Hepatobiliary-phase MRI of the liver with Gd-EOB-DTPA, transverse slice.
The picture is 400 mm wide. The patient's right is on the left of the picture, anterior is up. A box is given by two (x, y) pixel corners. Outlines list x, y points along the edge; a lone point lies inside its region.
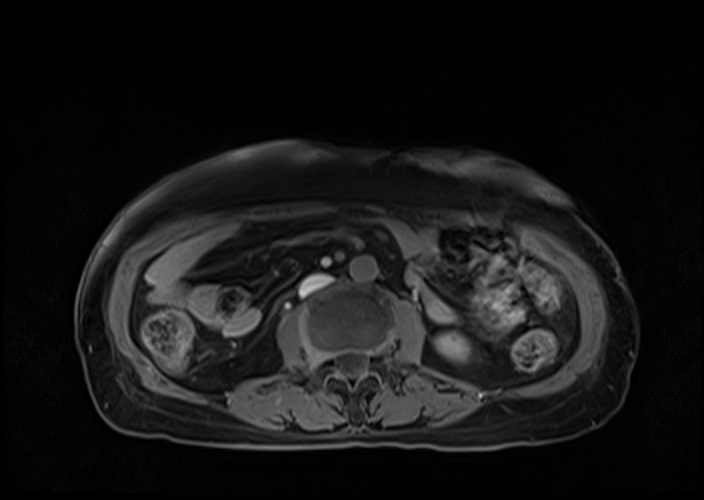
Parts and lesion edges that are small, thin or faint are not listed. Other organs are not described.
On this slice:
- Right paraspinal muscle group (erector spinae): outline (282, 386) (301, 388) (308, 396) (318, 392) (339, 396) (343, 402) (339, 413) (345, 421) (323, 429) (306, 429) (297, 419) (286, 419) (275, 427) (268, 427) (238, 415) (232, 407) (236, 398) (254, 394) (265, 396)
- Left paraspinal muscle group (erector spinae): outline (410, 376) (421, 376) (440, 394) (471, 396) (475, 407) (449, 421) (436, 421) (424, 417) (423, 413) (407, 423) (388, 425) (383, 419) (374, 419) (374, 398) (386, 390) (401, 394)